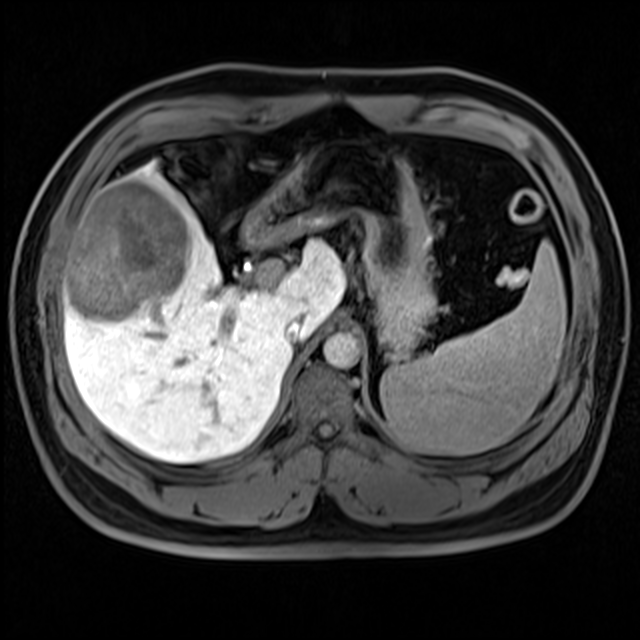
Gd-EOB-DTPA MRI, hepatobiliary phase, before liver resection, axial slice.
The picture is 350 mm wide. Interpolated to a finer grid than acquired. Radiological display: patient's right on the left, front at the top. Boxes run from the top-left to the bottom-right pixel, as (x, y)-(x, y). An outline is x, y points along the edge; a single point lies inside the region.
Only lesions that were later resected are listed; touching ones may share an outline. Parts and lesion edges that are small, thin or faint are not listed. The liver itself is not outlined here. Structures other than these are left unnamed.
Spleen: outline (542, 240) (547, 240) (555, 264) (563, 333) (551, 379) (535, 405) (507, 435) (481, 451) (426, 449) (404, 439) (386, 415) (384, 374) (402, 364) (421, 362) (446, 342) (479, 334) (515, 312) (530, 289). Lesion: (66, 174)-(193, 325), measuring 87 mm on this slice.